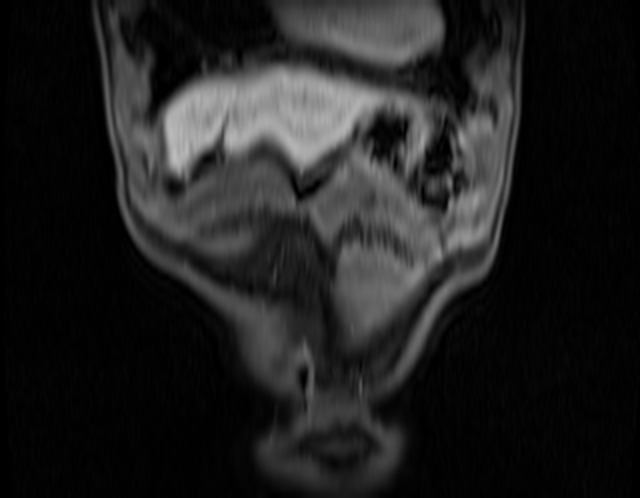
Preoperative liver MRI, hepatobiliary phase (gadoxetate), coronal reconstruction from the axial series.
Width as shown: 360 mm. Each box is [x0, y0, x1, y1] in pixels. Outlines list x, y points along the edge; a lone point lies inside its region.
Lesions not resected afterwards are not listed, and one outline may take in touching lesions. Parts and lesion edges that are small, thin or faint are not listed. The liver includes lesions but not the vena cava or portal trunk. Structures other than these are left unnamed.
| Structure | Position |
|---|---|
| liver | outline 259,68 322,68 325,75 348,75 381,104 355,119 355,129 336,155 302,173 290,166 282,148 241,148 225,161 221,131 214,148 184,167 173,167 166,132 160,129 166,101 178,100 201,81 256,75 |
No resected lesion lies on this slice.